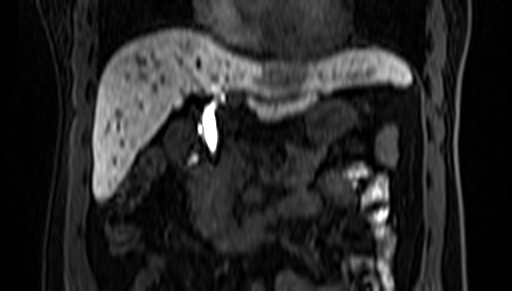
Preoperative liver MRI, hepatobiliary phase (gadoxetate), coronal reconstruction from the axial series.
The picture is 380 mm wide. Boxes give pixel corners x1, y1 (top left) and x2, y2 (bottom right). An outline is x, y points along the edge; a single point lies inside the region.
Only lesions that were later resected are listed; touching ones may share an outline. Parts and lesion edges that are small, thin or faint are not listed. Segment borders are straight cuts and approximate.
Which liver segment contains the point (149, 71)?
Segment VIII.
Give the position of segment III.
Outline 254,97 315,97 315,99 306,108 301,108 298,112 287,112 285,116 275,116 273,120 264,120 262,116 258,116 250,103.
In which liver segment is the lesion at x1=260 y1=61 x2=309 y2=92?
Segment II.
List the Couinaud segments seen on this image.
Segments II, III, IV, V and VIII.
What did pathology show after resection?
Hepatocellular carcinoma.